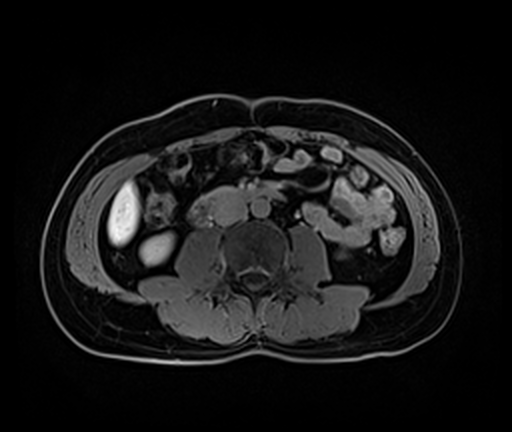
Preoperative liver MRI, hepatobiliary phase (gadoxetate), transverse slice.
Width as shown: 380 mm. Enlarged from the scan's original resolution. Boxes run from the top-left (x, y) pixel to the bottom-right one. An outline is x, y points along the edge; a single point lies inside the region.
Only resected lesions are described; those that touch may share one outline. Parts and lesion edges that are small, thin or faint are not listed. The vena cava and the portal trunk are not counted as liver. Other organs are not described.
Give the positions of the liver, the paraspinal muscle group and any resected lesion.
Liver: outline 126,184 131,184 135,194 135,227 125,241 116,243 110,237 110,214 118,192. The right paraspinal muscle group lies at outline 194,294 203,294 212,306 217,304 224,310 228,298 243,300 251,308 251,323 245,333 233,343 218,343 211,337 182,335 171,325 160,323 156,308 174,300 187,300. The left paraspinal muscle group is seen at outline 300,294 313,296 322,304 355,310 359,314 359,321 353,329 344,329 323,337 304,337 289,343 274,341 260,329 258,304 266,298 281,300 285,312 288,304.